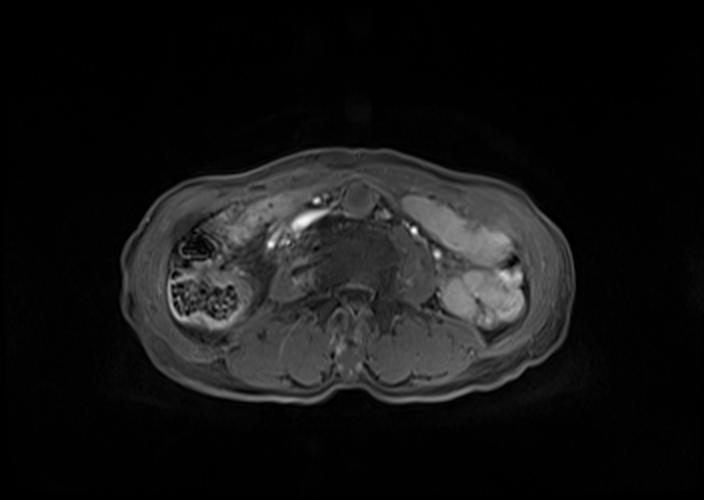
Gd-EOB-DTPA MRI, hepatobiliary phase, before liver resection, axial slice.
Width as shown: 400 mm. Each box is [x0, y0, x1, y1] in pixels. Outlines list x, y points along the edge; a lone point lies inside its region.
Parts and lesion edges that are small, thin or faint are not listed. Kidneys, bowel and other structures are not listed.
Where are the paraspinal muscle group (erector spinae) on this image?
The right paraspinal muscle group (erector spinae) occupies outline 308,324 337,340 335,351 327,358 327,371 315,383 302,385 284,373 277,379 287,380 287,387 260,387 244,381 230,369 230,356 240,346 251,346 256,342 265,344 293,334. Left paraspinal muscle group (erector spinae): outline 408,318 419,318 430,336 434,328 439,328 471,356 471,365 457,377 439,385 418,385 412,381 413,373 399,381 384,379 368,365 372,359 368,346 384,336 395,338 396,328.